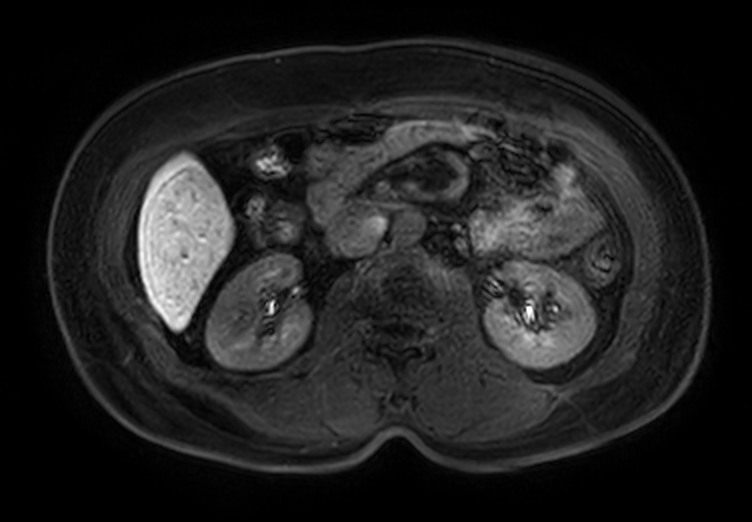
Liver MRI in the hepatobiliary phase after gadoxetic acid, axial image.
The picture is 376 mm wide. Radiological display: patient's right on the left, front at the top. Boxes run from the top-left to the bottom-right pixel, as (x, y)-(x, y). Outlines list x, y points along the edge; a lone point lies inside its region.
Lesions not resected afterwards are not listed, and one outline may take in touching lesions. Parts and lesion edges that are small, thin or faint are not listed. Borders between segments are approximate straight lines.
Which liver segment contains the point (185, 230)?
Segment V.
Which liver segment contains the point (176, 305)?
Segment VI.
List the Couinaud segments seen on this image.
Segments V and VI.